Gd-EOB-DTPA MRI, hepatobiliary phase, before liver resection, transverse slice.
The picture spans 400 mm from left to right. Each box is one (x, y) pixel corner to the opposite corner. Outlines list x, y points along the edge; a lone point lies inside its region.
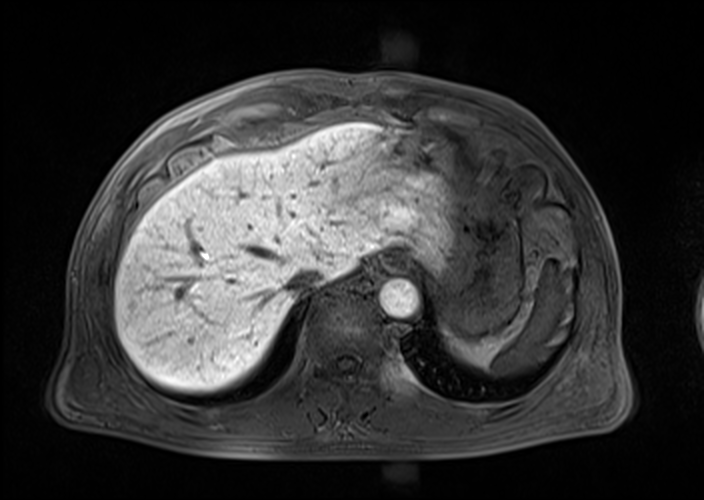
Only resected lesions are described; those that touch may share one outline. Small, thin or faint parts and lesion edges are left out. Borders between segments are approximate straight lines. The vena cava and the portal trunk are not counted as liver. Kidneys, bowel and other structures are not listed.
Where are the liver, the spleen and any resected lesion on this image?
The liver is seen at outline 340,124 375,126 386,166 431,174 443,184 451,230 443,265 434,269 411,245 388,243 358,257 351,271 335,279 302,267 287,280 295,299 245,373 215,389 180,389 144,373 116,325 116,278 142,218 212,160 273,152. The spleen is seen at outline 554,284 559,286 559,305 553,316 549,335 539,343 529,342 523,365 494,367 494,360 511,354 512,350 518,347 522,332 534,321 538,306 544,303.